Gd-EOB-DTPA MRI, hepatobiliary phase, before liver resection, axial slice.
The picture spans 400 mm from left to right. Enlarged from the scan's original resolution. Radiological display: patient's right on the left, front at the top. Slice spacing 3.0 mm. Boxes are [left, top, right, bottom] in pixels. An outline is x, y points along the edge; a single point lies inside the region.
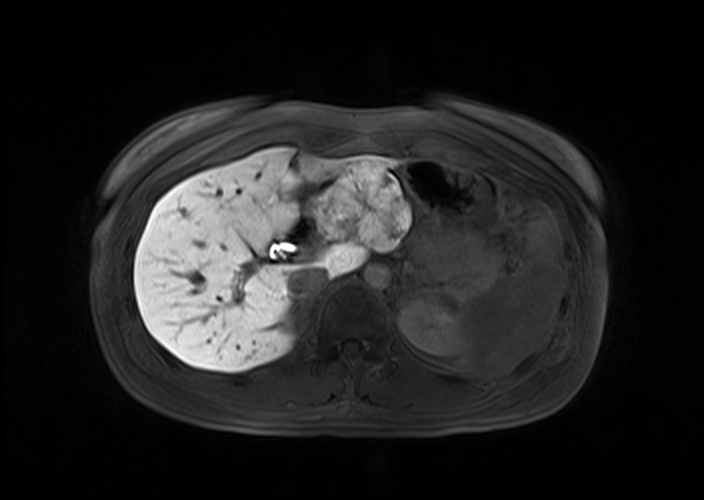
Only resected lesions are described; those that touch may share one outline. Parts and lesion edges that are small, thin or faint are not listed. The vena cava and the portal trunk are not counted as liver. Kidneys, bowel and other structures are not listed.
{"liver": "outline 284,146 295,150 289,165 301,178 293,190 301,208 297,223 272,233 259,217 248,217 237,226 237,233 260,266 285,264 289,268 291,305 287,317 293,347 279,359 247,371 194,367 170,353 148,331 136,301 134,258 146,222 156,202 182,180 258,150 and outline 306,154 326,160 362,154 395,158 399,163 388,167 387,171 397,178 411,206 411,227 403,243 391,253 372,253 366,249 365,259 353,271 328,275 327,269 318,267 316,260 330,242 322,239 314,227 312,202 336,176 328,177 319,185 310,181 300,173 300,158", "spleen": "outline 530,258 549,258 557,280 557,299 547,318 545,337 513,365 490,371 484,367 480,341 484,308 496,292 512,283 514,274 527,266", "liver lesion": "outline 368,166 379,166 395,176 411,206 411,227 403,243 391,253 372,253 347,241 330,243 322,239 314,227 314,204 320,190 340,174; 57 mm across on this slice"}